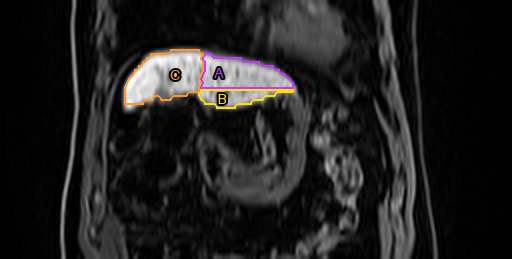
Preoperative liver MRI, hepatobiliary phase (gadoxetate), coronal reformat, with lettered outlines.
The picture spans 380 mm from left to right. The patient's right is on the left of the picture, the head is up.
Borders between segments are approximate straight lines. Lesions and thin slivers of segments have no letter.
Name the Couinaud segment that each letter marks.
A: segment II
B: segment III
C: segment IV